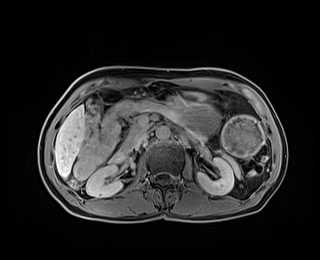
Hepatobiliary-phase MRI of the liver with Gd-EOB-DTPA, axial image.
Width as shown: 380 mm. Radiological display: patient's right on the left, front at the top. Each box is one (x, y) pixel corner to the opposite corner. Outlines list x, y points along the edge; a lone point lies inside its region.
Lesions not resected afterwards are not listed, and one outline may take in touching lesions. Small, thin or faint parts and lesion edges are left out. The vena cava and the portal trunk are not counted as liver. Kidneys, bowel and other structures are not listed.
The liver lies at outline 81,104 83,105 84,110 83,136 77,154 72,162 70,174 64,180 59,174 56,165 56,139 63,123 and point (201, 97). The right paraspinal musculature lies at outline 150,191 157,192 160,196 160,203 154,207 156,211 151,214 140,212 135,214 108,215 90,210 86,205 88,201 114,201 124,197 131,192 141,192 143,194 146,194. The left paraspinal musculature occupies outline 184,192 198,193 202,196 205,196 210,202 217,200 235,200 238,203 238,206 229,211 201,214 196,216 193,216 191,213 173,212 172,206 167,202 168,193 175,193 180,198.